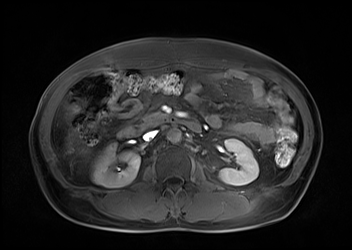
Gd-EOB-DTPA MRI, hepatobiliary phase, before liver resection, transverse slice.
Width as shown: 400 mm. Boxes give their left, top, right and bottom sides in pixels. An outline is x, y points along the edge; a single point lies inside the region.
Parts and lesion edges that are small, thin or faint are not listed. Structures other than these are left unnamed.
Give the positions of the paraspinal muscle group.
Right paraspinal muscle group: outline (141, 191) (151, 191) (156, 195) (158, 199) (167, 197) (172, 200) (172, 205) (164, 219) (161, 221) (155, 221) (147, 218) (129, 218) (112, 212) (104, 205) (104, 199) (112, 192). The left paraspinal muscle group lies at outline (200, 192) (239, 193) (248, 199) (249, 207) (244, 213) (228, 219) (199, 219) (196, 221) (190, 221) (185, 216) (186, 213) (180, 205) (179, 200) (184, 196) (193, 197).